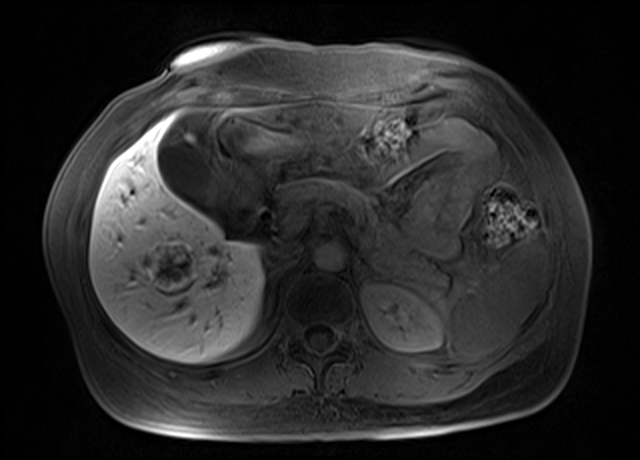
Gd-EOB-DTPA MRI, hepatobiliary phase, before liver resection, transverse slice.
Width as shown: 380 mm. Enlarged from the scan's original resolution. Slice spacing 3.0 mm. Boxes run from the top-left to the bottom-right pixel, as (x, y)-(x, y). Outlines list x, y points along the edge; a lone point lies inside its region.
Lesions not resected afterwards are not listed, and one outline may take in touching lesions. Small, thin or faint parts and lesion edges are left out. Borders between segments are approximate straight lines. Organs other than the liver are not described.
Segment 5: outline (168, 116) (173, 116) (173, 119) (165, 126) (165, 135) (157, 144) (157, 169) (165, 187) (215, 224) (226, 242) (251, 246) (259, 262) (259, 277) (196, 271) (183, 261) (148, 263) (90, 259) (94, 208) (110, 166). Segment 6 occupies (90, 260)-(261, 363). The hepatic lesion occupies (146, 240)-(195, 293), in segments 5 and 6, 33 mm across on this slice.